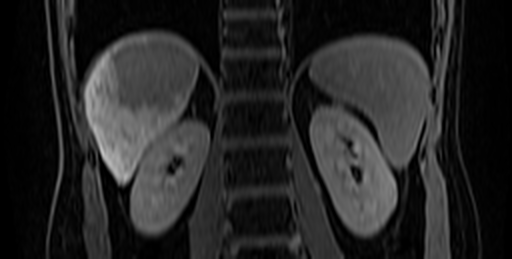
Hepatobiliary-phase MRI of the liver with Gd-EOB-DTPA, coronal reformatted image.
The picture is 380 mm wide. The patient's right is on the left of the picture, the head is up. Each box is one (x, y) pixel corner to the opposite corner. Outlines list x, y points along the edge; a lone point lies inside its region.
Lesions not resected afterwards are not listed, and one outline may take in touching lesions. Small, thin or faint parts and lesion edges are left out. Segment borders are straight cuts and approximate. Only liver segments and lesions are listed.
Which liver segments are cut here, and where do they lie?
Segment VI occupies outline 86,109 181,109 181,112 173,124 169,124 158,137 154,137 145,146 131,176 126,181 119,181 102,156. Segment VII lies at outline 141,32 164,32 166,36 174,36 176,40 180,40 195,53 199,75 193,78 195,87 191,95 183,102 181,108 86,108 86,86 96,61 119,40 125,40 127,36 139,36. The focal liver lesion lies at outline 137,36 170,36 185,45 185,53 195,53 199,74 193,78 195,87 175,108 128,108 112,99 110,94 118,90 104,83 110,79 104,74 112,67 112,53 118,45 130,45, lying in segment VII, measuring 71 mm on this slice, hypointense to the surrounding liver.